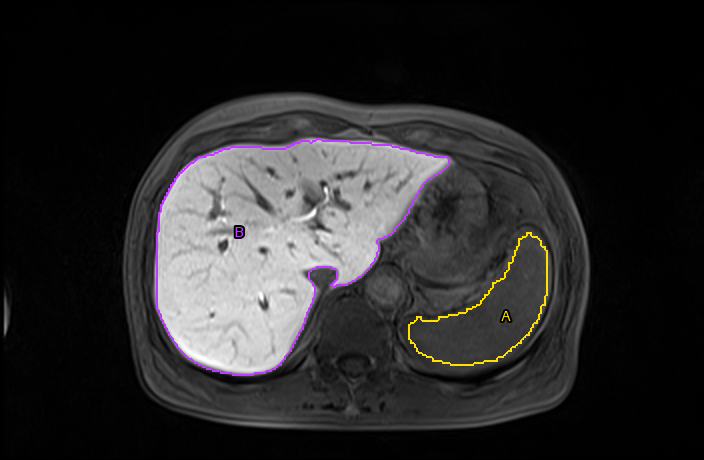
Gd-EOB-DTPA MRI, hepatobiliary phase, before liver resection, axial slice, with lettered outlines.
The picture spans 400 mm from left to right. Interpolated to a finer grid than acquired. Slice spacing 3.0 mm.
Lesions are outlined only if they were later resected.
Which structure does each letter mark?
A: spleen
B: liver